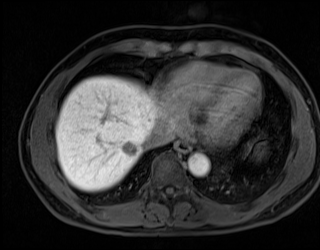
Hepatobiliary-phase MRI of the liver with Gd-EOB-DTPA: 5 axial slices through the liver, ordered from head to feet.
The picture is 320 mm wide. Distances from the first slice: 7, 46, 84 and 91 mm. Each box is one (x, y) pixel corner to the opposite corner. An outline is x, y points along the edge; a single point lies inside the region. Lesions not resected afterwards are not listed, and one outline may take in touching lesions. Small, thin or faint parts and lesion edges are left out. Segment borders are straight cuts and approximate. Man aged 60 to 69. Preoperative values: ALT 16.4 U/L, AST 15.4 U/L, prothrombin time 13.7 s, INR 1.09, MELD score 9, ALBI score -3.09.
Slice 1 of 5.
Cuts segments 4, 7 and 8. Focal liver lesion at (122, 141) to (137, 156), in segment 7, 17 mm across on this slice, hypointense relative to the liver.
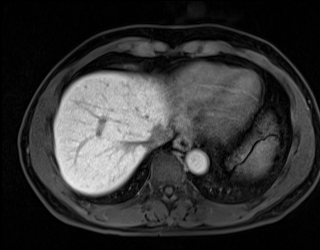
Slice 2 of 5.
Cuts segments 2, 4, 7 and 8. Focal liver lesion at (122, 142) to (134, 153), located in segment 7, longest diameter 14 mm here, darker than the surrounding parenchyma.
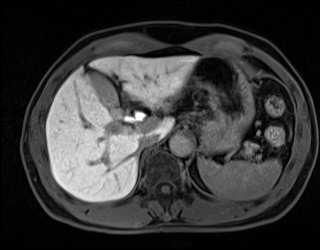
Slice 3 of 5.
Cuts segments 1, 3, 4, 5 and 6.
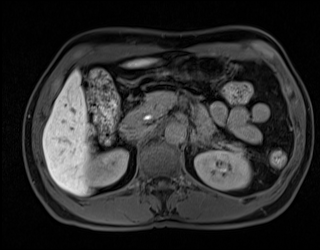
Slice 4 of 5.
Cuts segments 5 and 6.
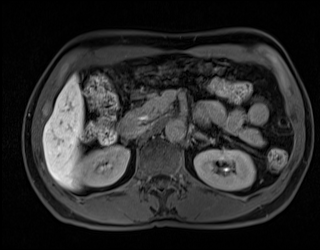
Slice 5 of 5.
Cuts segments 5 and 6.
Impression: focal liver lesion in segment 7, up to 18 mm across; later resected. Histology of the resected specimen: hepatocellular carcinoma. Pathology of the surrounding liver: fibrosis or cirrhosis.
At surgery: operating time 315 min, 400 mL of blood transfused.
Outcome: post-hepatectomy liver failure, grade B/C.